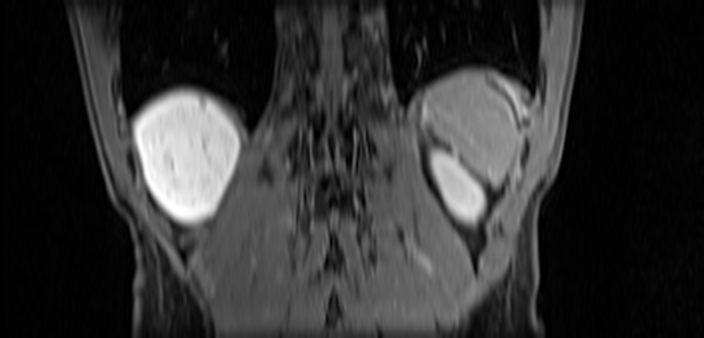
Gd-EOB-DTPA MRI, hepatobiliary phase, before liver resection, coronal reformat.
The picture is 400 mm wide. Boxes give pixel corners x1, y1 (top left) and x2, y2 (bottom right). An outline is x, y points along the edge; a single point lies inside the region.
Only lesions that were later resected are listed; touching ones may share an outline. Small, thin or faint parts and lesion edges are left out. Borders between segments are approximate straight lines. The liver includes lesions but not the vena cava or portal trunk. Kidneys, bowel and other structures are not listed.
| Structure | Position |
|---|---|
| liver | outline 175,90 192,90 195,95 206,95 209,100 214,100 231,122 239,143 237,157 217,204 208,216 198,216 196,221 181,221 152,194 136,141 136,122 142,112 153,100 172,95 |
| spleen | outline 457,74 478,74 501,96 511,112 511,141 500,184 489,184 490,175 486,170 475,168 460,143 454,141 452,133 432,120 428,104 430,96 |